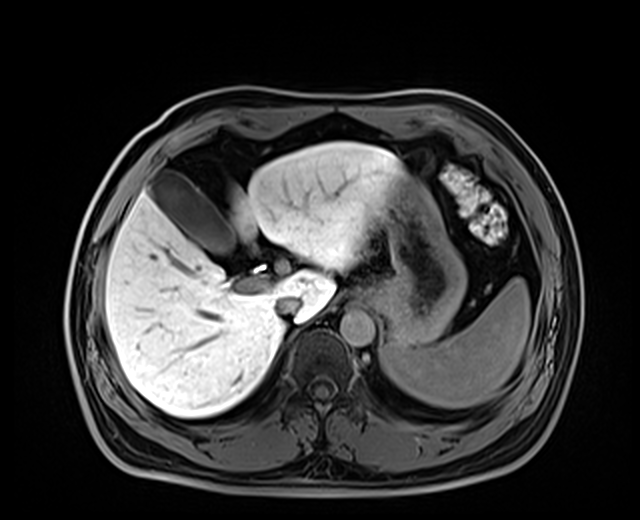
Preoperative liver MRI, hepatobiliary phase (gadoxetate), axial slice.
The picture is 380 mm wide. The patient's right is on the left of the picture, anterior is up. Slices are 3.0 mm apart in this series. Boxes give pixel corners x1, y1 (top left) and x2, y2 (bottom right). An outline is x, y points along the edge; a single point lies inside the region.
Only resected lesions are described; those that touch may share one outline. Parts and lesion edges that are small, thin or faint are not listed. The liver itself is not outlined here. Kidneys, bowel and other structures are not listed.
The spleen is seen at outline 516,280 523,282 527,294 525,335 515,363 493,391 473,401 440,401 424,397 412,391 409,385 394,379 388,366 384,365 384,350 388,344 395,344 406,352 439,350 467,332.